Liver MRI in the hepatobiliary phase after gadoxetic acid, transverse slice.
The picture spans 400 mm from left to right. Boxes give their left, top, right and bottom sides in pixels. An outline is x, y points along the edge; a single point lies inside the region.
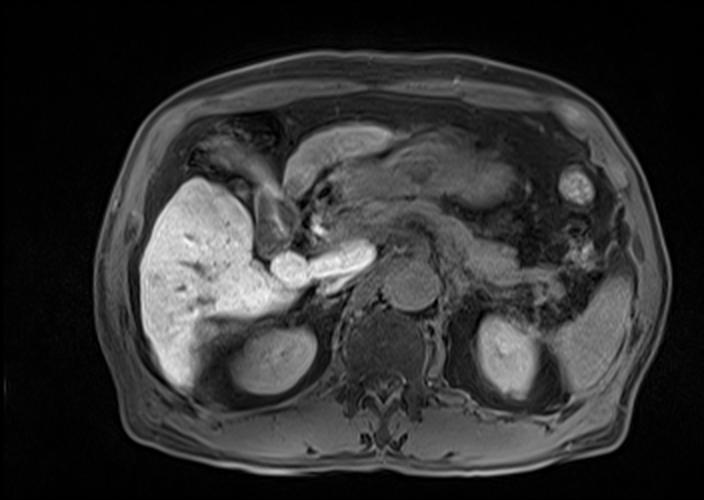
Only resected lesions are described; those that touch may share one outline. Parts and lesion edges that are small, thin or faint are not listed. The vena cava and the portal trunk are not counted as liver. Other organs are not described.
{"liver": "outline (190, 180) (221, 188) (243, 206) (251, 220) (251, 259) (266, 272) (284, 254) (293, 254) (309, 266) (310, 258) (339, 250) (342, 242) (356, 238) (367, 238) (367, 243) (375, 246) (375, 257) (365, 267) (347, 273) (310, 275) (287, 301) (265, 311) (204, 317) (193, 348) (193, 377) (182, 385) (168, 379) (144, 331) (140, 264) (158, 216) and outline (352, 126) (379, 128) (387, 132) (387, 139) (379, 149) (330, 159) (315, 170) (317, 177) (303, 195) (290, 195) (284, 183) (290, 156) (297, 154) (308, 138) (320, 132)", "spleen": "left=556, top=276, right=625, bottom=387", "right back muscle group (paraspinal)": "left=220, top=404, right=375, bottom=455", "left back muscle group (paraspinal)": "left=384, top=406, right=545, bottom=461"}